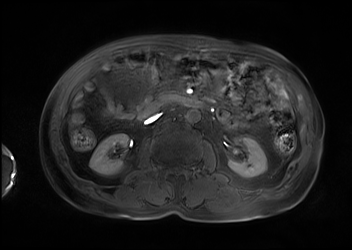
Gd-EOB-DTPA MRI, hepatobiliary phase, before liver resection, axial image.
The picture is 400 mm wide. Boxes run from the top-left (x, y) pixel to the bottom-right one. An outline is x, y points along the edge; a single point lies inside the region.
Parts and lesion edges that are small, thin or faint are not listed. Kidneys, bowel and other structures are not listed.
{"right paraspinal musculature": "(155, 191)", "left paraspinal musculature": "outline 201,178 215,182 223,187 238,190 243,196 241,202 231,209 221,211 214,211 208,208 203,201 193,206 188,205 187,199 182,192 182,186 188,181"}